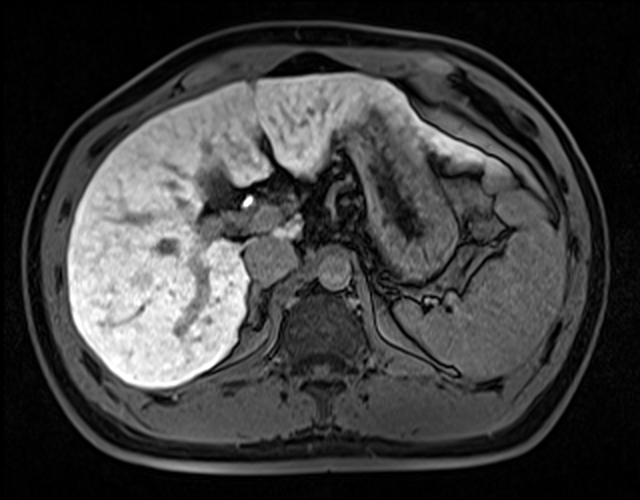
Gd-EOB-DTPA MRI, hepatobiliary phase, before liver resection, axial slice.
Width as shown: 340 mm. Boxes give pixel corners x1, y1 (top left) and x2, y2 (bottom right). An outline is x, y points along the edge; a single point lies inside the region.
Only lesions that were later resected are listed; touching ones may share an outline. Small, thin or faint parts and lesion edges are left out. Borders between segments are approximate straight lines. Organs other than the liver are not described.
{"segment III": "(298, 113)", "segment IV": "(221, 127)", "segment V": "(147, 193)", "segment VI": "(157, 316)"}
No lesion that was later resected is cut by this slice.